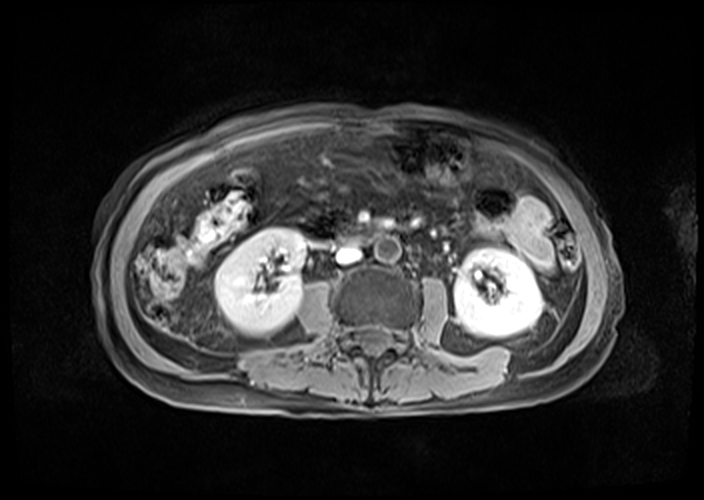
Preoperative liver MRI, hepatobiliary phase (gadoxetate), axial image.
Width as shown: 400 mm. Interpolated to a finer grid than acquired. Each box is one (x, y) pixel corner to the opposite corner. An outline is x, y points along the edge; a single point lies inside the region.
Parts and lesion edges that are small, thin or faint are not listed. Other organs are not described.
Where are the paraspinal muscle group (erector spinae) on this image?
The right paraspinal muscle group (erector spinae) occupies (252, 362) to (363, 399). The left paraspinal muscle group (erector spinae) lies at (382, 364) to (503, 401).